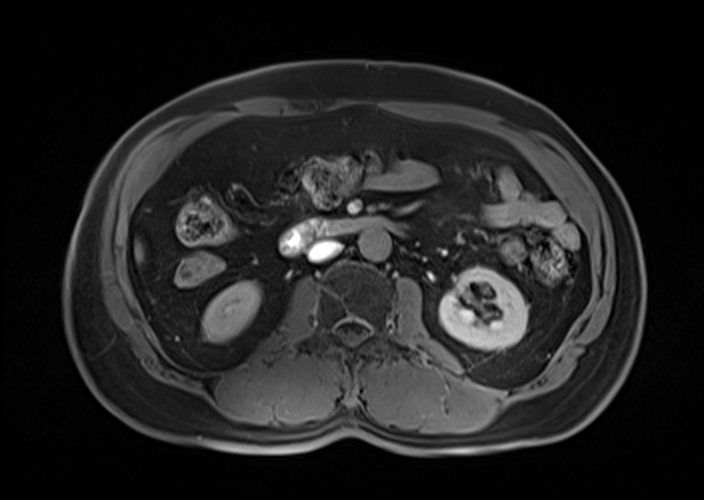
Preoperative liver MRI, hepatobiliary phase (gadoxetate), axial image.
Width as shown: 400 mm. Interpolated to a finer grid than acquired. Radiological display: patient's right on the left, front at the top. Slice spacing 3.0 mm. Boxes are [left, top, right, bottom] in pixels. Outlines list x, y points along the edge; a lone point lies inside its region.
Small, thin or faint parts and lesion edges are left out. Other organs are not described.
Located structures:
- Right paraspinal musculature: [216, 354, 341, 421]
- Left paraspinal musculature: [360, 358, 493, 433]